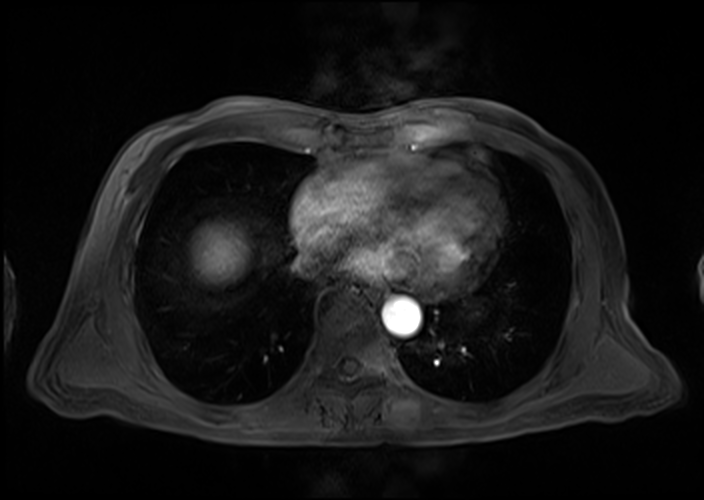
Hepatobiliary-phase MRI of the liver with Gd-EOB-DTPA, axial image.
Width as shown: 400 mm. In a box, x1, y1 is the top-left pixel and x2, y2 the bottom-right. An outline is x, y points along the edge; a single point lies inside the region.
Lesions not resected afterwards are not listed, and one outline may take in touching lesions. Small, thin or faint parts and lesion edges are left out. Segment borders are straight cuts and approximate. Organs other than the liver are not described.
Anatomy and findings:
- Segment VIII: outline 214,220 237,222 247,228 251,236 251,261 239,279 229,283 206,281 190,263 190,240 200,226
This slice passes through no resected lesion.